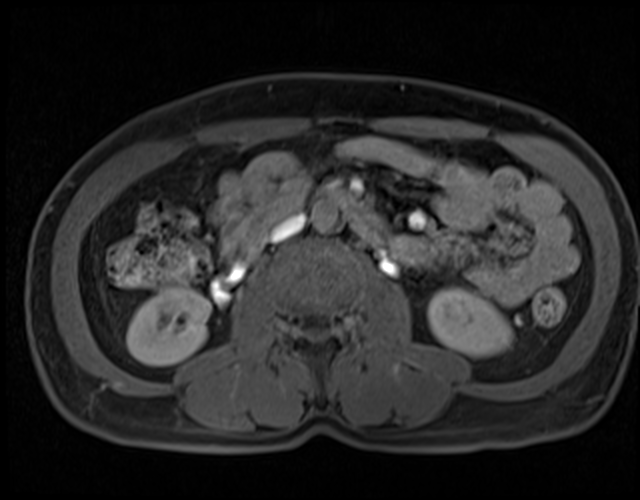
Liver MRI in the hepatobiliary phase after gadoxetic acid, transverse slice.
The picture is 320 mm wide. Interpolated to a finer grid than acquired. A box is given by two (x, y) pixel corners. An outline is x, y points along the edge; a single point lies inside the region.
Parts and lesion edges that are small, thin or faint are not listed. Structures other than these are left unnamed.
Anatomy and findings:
- Right paraspinal muscle group (erector spinae): (188, 354)-(311, 429)
- Left paraspinal muscle group (erector spinae): (324, 344)-(451, 425)